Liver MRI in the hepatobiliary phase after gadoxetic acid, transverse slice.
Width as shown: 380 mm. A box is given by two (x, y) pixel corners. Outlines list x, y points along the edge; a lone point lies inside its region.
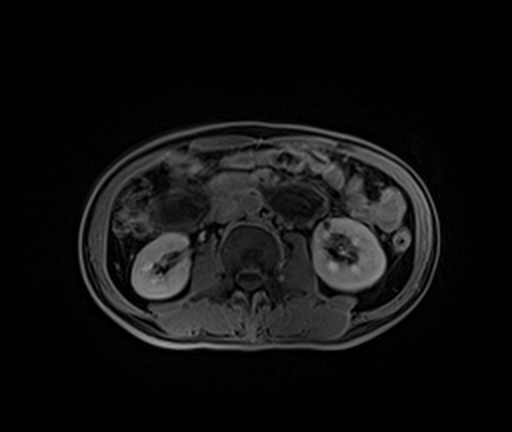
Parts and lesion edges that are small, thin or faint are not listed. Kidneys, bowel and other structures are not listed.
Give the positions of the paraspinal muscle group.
Right paraspinal muscle group: (158, 298)-(245, 333). Left paraspinal muscle group: (258, 296)-(349, 337).